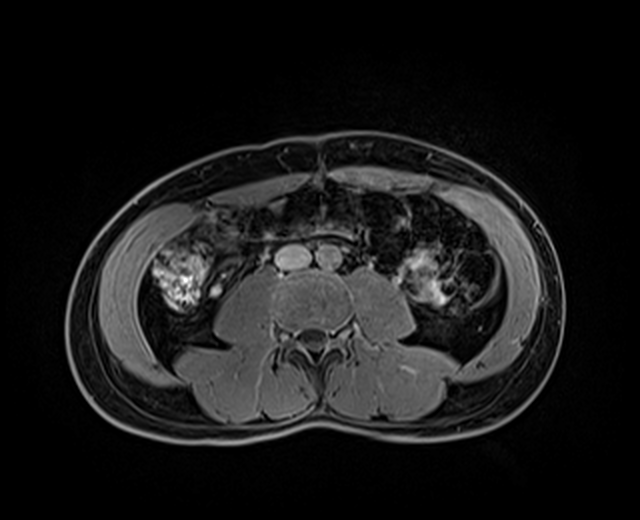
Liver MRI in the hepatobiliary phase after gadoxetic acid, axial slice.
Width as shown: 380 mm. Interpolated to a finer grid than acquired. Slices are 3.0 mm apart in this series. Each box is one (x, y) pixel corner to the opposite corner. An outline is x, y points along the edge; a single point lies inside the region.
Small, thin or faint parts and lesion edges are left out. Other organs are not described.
Right paraspinal muscle group: outline 264,362 269,362 272,370 278,364 293,364 303,370 317,394 317,401 281,417 262,413 257,419 238,423 233,419 220,421 196,397 196,384 200,380 238,366. The left paraspinal muscle group is seen at outline 362,356 387,360 398,366 407,366 418,374 437,378 443,382 443,393 431,407 413,415 390,417 383,411 369,415 342,411 330,401 330,372 334,364 346,360 357,362.